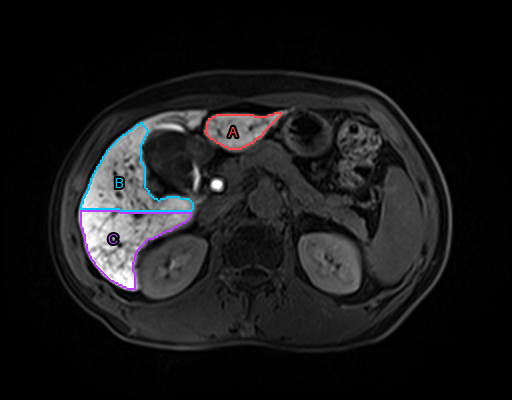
Liver MRI in the hepatobiliary phase after gadoxetic acid, transverse slice, with regions outlined and lettered.
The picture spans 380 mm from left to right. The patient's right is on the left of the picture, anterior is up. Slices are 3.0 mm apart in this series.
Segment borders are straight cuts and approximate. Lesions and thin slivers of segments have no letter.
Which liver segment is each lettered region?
A: segment III
B: segment V
C: segment VI